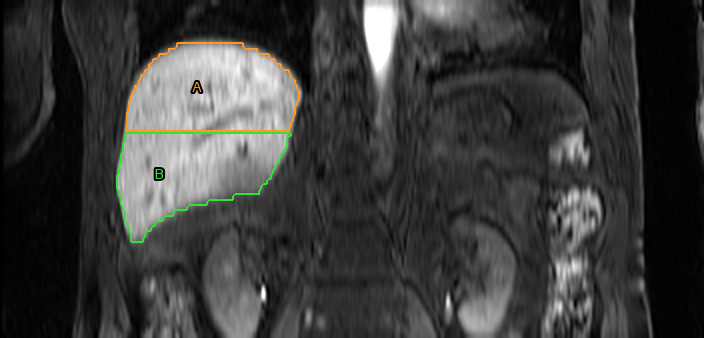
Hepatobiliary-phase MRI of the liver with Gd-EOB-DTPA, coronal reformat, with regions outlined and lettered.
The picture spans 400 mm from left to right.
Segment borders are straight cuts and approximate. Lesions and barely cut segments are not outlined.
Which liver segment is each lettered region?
A: segment VII
B: segment VI